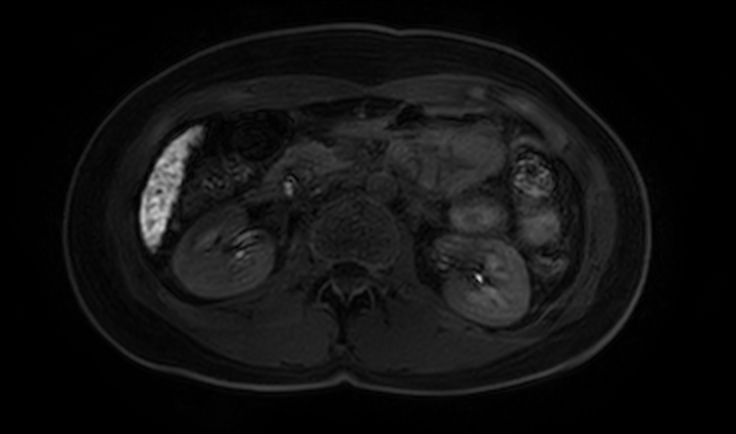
Gadoxetic acid (Gd-EOB-DTPA) enhanced liver MRI, hepatobiliary phase, axial slice.
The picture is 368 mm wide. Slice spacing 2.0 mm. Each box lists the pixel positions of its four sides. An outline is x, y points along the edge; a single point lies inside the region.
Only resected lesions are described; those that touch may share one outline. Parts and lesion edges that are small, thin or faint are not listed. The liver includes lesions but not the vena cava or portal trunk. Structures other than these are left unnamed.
The liver lies at outline (202, 126) (195, 138) (195, 145) (187, 152) (183, 160) (173, 201) (165, 212) (163, 231) (153, 245) (150, 245) (142, 227) (142, 214) (144, 213) (142, 198) (148, 185) (150, 170) (154, 162) (176, 140) (179, 140) (186, 132). Right paraspinal muscle group (erector spinae): outline (284, 290) (299, 290) (305, 294) (306, 308) (327, 312) (337, 320) (339, 333) (325, 359) (315, 363) (254, 363) (216, 347) (194, 327) (208, 314) (235, 312). The left paraspinal muscle group (erector spinae) lies at outline (392, 300) (417, 304) (457, 322) (474, 336) (487, 338) (483, 353) (471, 363) (439, 371) (400, 371) (370, 365) (354, 349) (350, 324) (366, 312) (391, 316).
This slice passes through no resected lesion.